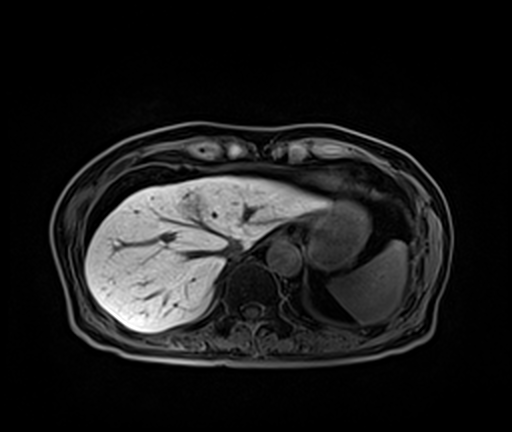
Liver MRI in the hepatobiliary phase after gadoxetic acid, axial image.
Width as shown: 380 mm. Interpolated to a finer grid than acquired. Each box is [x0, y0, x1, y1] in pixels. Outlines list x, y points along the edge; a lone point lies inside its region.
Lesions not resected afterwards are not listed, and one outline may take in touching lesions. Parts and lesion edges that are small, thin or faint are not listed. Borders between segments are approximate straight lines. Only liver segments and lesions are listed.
Segment 2 occupies outline 218,176 279,182 304,194 321,198 327,205 282,221 255,241 249,237 238,239 232,237 230,231. Segment 4: outline 216,176 231,237 224,237 170,203 159,193 148,189. Segment 7 occupies outline 88,254 215,254 223,260 223,265 211,282 209,303 197,317 161,331 138,331 114,317 98,303 90,291 86,279. Segment 8 occupies outline 146,188 159,194 204,226 221,234 227,240 225,247 215,253 88,253 90,242 100,224 126,198. The focal liver lesion is seen at outline 188,194 199,194 209,202 209,211 201,219 184,219 178,213 178,202, located in segment 4, measuring 25 mm on this slice, hypointense relative to the liver.